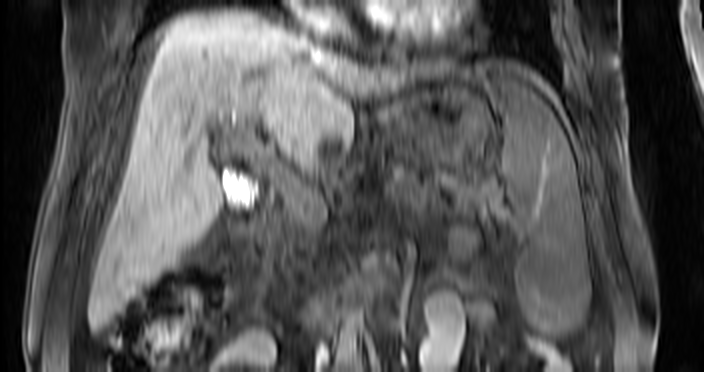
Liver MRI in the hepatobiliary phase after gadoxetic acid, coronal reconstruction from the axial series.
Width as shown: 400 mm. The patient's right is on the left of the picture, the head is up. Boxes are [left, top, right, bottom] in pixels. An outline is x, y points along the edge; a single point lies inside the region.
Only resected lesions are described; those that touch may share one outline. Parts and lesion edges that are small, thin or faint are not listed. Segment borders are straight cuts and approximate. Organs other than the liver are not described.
Findings:
- Segment I (caudate lobe): outline 311,76 322,76 338,87 343,94 341,103 353,111 353,143 345,161 340,168 323,168 320,173 286,161 276,143 278,135 268,132 268,111 260,109 261,105 282,105 300,82
- Segment II (left lateral section, superior): outline 307,46 325,47 337,58 354,58 357,64 416,64 417,79 410,86 399,86 396,92 373,92 370,98 345,98 340,88 322,75 311,75 308,80 302,80 302,65 310,56
- Segment IV (left medial section): outline 267,17 271,23 282,23 293,35 304,35 309,56 301,65 295,91 282,104 261,104 256,109 244,100 258,85 254,65 268,62
- Segment V (right anterior section, inferior): outline 140,110 261,115 205,129 209,161 223,181 217,219 176,266 163,266 155,283 129,295 93,336 88,297 112,265 108,228
- Segment VI (right posterior section, inferior): outline 104,233 107,233 107,236 113,239 111,248 107,251 107,260 111,263 111,265 107,268 106,278 96,278 96,268 100,260 100,251 104,242
- Segment VIII (right anterior section, superior): outline 195,6 254,6 265,18 265,33 269,36 265,47 267,62 253,65 257,71 253,77 257,85 243,100 245,105 254,105 255,109 140,109 146,77 168,24 183,12 192,12
- Lesion: [312, 128, 345, 168]; in segment I; measuring 27 mm on this slice; darker than the surrounding parenchyma